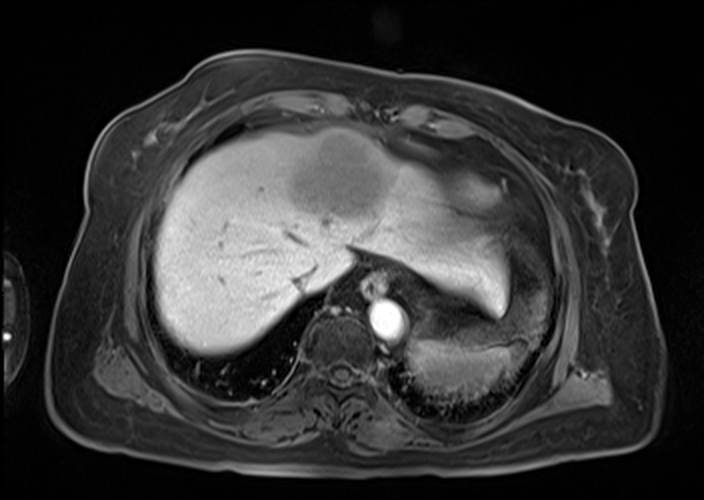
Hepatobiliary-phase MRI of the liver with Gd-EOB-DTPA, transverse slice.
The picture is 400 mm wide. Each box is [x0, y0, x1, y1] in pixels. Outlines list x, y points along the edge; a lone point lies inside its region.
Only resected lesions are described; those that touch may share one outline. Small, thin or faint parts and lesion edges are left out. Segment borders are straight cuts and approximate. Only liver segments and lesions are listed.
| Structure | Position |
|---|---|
| segment 1 | outline 334,248 347,248 353,252 351,269 315,293 306,293 302,287 302,278 314,273 314,262 318,256 |
| segment 2 | outline 330,128 351,130 394,160 419,166 433,178 443,205 471,222 485,247 503,256 507,299 501,317 494,317 467,289 424,277 399,259 363,247 328,249 |
| segment 4 | outline 324,128 329,128 329,225 327,251 321,255 194,163 234,140 257,138 272,130 315,134 |
| segment 7 | outline 160,292 299,292 299,299 249,341 227,351 196,351 180,345 166,331 160,319 |
| segment 8 | outline 194,164 319,254 313,267 295,278 295,291 158,291 156,238 172,194 |
| liver lesion | outline 332,128 351,130 367,140 389,176 383,205 369,221 322,223 315,215 298,207 292,197 292,170 314,151 322,134; located in segment 2, extending into segment 4; 57 mm across on this slice; hypointense to the surrounding liver |